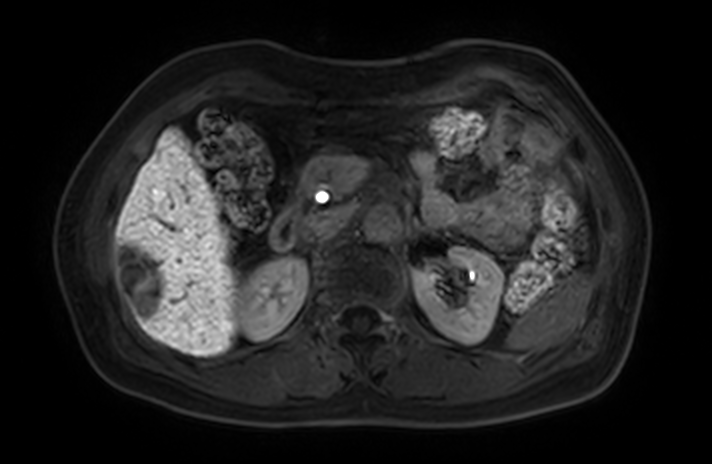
Hepatobiliary-phase MRI of the liver with Gd-EOB-DTPA, axial slice.
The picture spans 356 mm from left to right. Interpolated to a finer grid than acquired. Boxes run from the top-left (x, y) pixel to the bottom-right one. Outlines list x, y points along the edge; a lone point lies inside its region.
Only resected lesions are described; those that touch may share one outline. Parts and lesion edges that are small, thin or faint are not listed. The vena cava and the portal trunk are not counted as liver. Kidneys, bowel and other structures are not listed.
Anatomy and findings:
- Liver: (116, 130) to (231, 355)
- Spleen: (512, 278) to (585, 347)
- Right paraspinal muscle group: (214, 346) to (357, 401)
- Left paraspinal muscle group: (374, 340) to (519, 397)
- Liver lesion: (116, 242) to (163, 319); longest diameter 41 mm here; hypointense relative to the liver